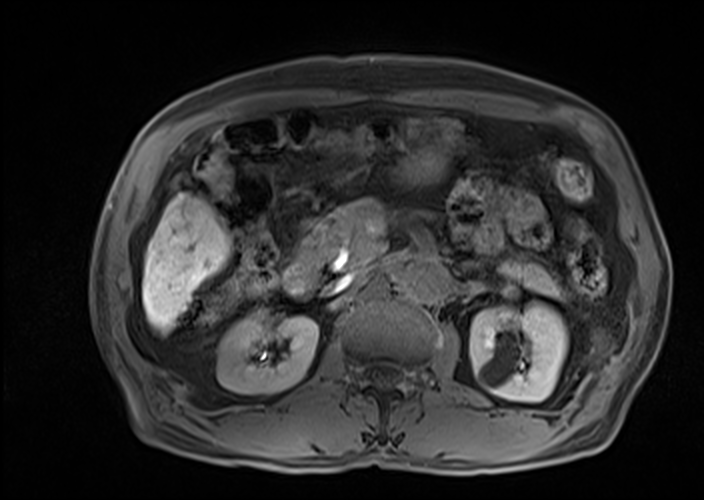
Gd-EOB-DTPA MRI, hepatobiliary phase, before liver resection, axial slice.
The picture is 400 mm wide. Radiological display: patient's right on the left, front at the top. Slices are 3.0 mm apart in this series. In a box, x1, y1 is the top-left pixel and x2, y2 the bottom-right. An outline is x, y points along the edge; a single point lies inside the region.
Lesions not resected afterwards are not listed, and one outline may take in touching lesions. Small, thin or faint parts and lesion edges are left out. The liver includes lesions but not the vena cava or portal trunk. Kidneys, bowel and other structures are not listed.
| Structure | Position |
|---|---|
| liver | x1=144 y1=194 x2=229 y2=329 |
| right back muscle group (paraspinal) | x1=218 y1=396 x2=375 y2=455 |
| left back muscle group (paraspinal) | x1=388 y1=402 x2=547 y2=457 |
No resected lesion lies on this slice.